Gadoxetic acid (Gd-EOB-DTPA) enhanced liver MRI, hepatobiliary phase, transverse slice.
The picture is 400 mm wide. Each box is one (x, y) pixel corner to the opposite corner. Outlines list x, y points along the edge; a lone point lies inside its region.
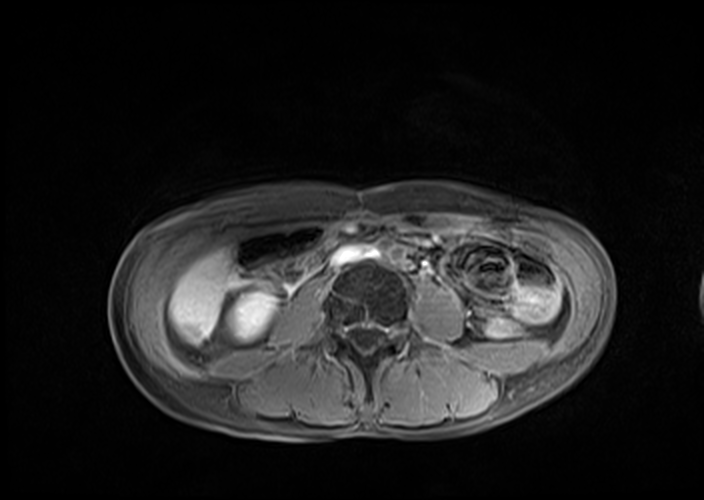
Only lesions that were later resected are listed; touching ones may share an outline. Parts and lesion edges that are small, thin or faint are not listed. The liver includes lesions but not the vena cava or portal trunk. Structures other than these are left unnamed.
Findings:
- Liver: outline 218,248 229,254 223,274 225,285 219,321 201,345 192,345 182,339 172,323 172,296 182,276
- Right paraspinal musculature: outline 294,354 329,364 347,382 351,401 355,404 351,417 341,421 316,421 296,415 295,411 252,413 242,407 240,392 244,384
- Left paraspinal musculature: outline 424,356 453,358 479,374 488,384 493,380 495,399 479,413 460,415 448,411 439,421 388,421 384,417 388,394 382,387 386,374 400,362 419,360
No resected lesion lies on this slice.